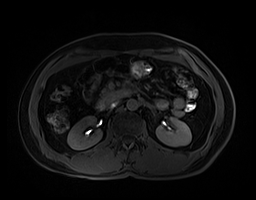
Preoperative liver MRI, hepatobiliary phase (gadoxetate), transverse slice.
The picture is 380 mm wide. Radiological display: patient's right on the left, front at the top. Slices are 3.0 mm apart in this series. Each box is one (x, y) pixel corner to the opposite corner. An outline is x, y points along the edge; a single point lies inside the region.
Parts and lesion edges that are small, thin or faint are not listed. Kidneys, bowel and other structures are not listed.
The right paraspinal muscle group (erector spinae) lies at (72, 149) to (127, 172). The left paraspinal muscle group (erector spinae) lies at (129, 149) to (187, 172).